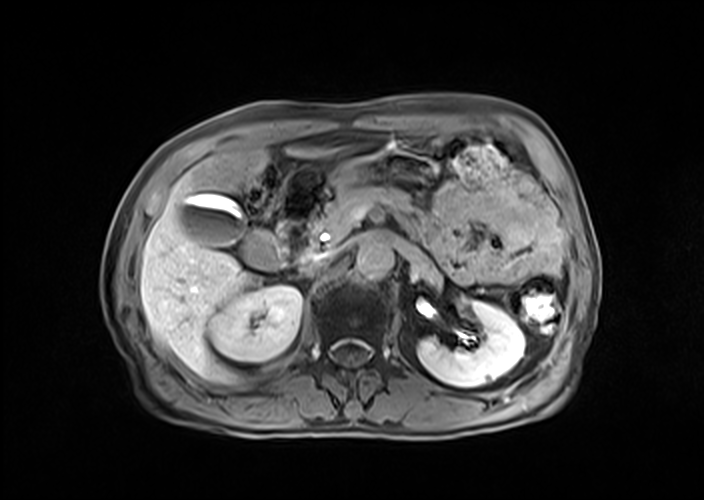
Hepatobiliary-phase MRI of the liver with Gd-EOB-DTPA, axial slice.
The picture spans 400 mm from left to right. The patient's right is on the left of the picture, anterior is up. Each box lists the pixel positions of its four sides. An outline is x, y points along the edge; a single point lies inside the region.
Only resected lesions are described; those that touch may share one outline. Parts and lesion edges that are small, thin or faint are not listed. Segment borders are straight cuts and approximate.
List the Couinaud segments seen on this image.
Segments IV, V and VI.
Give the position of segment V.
Outline (172, 196) (174, 202) (177, 200) (175, 213) (183, 233) (198, 246) (229, 256) (241, 272) (241, 281) (215, 305) (150, 321) (142, 299) (144, 252) (148, 238).
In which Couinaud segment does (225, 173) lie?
Segment IV.